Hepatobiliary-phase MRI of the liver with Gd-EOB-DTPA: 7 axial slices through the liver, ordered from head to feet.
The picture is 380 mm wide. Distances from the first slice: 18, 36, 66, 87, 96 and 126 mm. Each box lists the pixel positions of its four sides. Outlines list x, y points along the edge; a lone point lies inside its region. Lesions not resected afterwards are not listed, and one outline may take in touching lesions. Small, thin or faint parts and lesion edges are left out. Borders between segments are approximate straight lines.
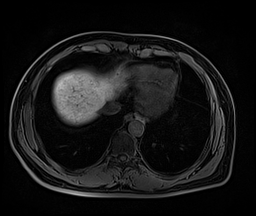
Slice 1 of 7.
Seen here: Couinaud segments II, IV, VII and VIII.
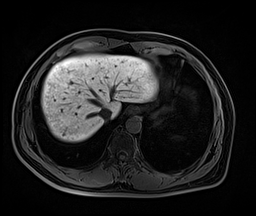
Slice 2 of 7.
Seen here: Couinaud segments I, II, IV, VII and VIII.
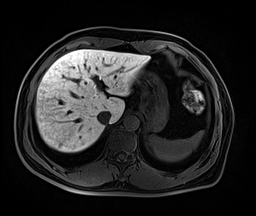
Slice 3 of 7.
Seen here: Couinaud segments I, III, IV, VII and VIII.
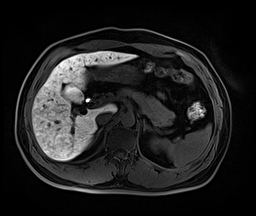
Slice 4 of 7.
Seen here: Couinaud segments I, III, IV, V and VI.
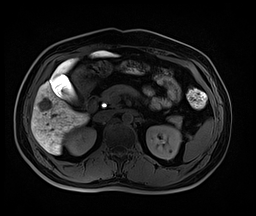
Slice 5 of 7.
Seen here: Couinaud segments III, IV, V and VI. Focal liver lesion at left=37, top=97, right=51, bottom=111, lying in Couinaud segment V, measuring 24 mm on this slice, hypointense relative to the liver.
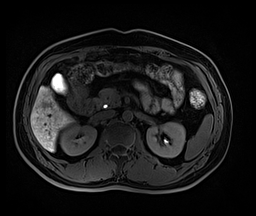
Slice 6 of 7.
Seen here: Couinaud segments V and VI. Focal liver lesion at left=41, top=101, right=52, bottom=107, located in Couinaud segment V, 18 mm across on this slice, hypointense relative to the liver.
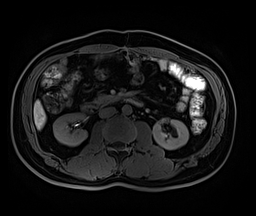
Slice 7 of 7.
Seen here: the liver.
Impression: focal liver lesion in Couinaud segment V, up to 24 mm across; later resected.